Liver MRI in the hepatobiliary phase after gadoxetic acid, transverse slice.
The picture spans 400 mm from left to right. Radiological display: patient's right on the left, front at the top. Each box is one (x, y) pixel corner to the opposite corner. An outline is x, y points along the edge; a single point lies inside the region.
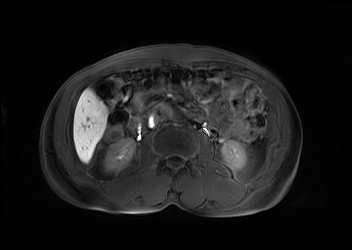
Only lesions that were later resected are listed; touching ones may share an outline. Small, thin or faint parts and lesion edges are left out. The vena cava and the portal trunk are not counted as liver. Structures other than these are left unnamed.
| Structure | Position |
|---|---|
| liver | outline 87,87 95,93 105,105 108,110 108,115 103,132 95,144 88,162 83,162 76,151 74,142 74,117 79,99 |
| right back muscle group (paraspinal) | outline 142,171 151,172 155,176 166,173 170,178 170,185 161,199 155,203 142,202 139,196 136,196 133,201 124,203 105,192 105,184 108,182 |
| left back muscle group (paraspinal) | outline 204,172 219,180 236,181 242,187 244,193 241,194 235,201 226,204 216,204 205,199 199,204 196,204 195,206 186,204 180,199 181,193 176,191 174,179 181,175 193,178 |
No lesion that was later resected is cut by this slice.